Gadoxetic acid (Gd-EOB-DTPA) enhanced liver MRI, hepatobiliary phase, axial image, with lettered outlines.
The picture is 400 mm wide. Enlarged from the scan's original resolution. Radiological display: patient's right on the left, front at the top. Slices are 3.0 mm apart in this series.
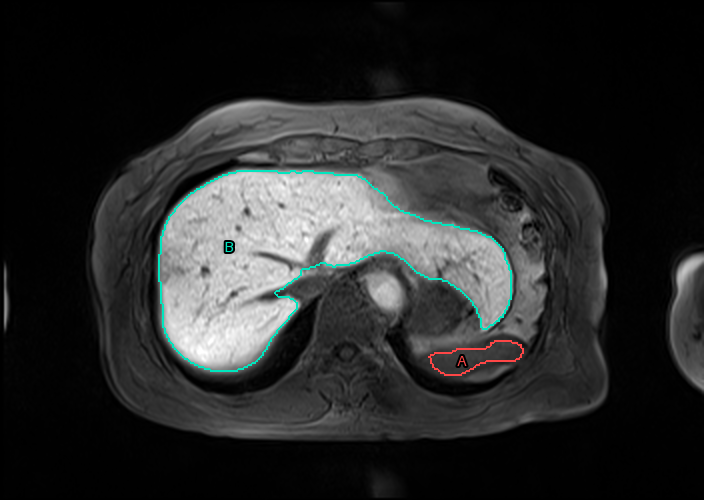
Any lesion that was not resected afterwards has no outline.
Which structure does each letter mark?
A: spleen
B: liver